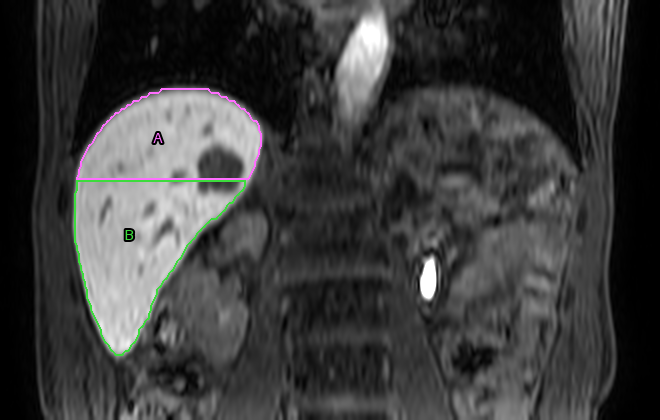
Gadoxetic acid (Gd-EOB-DTPA) enhanced liver MRI, hepatobiliary phase, coronal reformat, with lettered outlines.
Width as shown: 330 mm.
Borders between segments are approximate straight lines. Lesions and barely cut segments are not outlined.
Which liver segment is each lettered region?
A: segment VII
B: segment VI